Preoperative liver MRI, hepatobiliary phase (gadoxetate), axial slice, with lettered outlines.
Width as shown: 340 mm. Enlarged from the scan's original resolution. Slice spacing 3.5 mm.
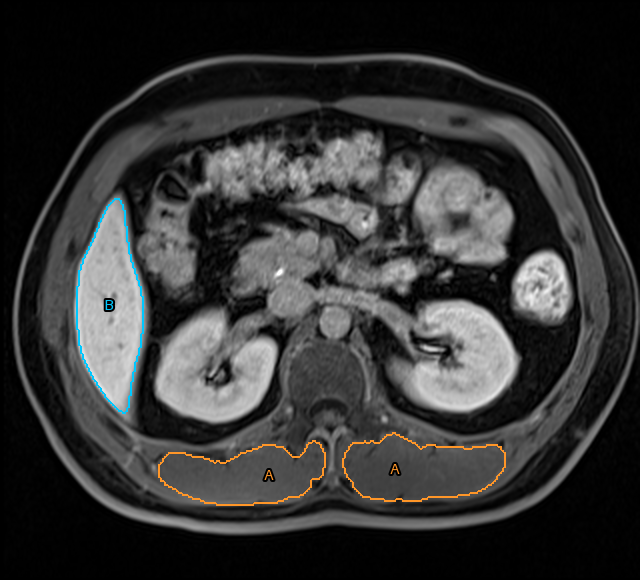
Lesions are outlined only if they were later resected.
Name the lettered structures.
A: back muscle group (paraspinal)
B: liver